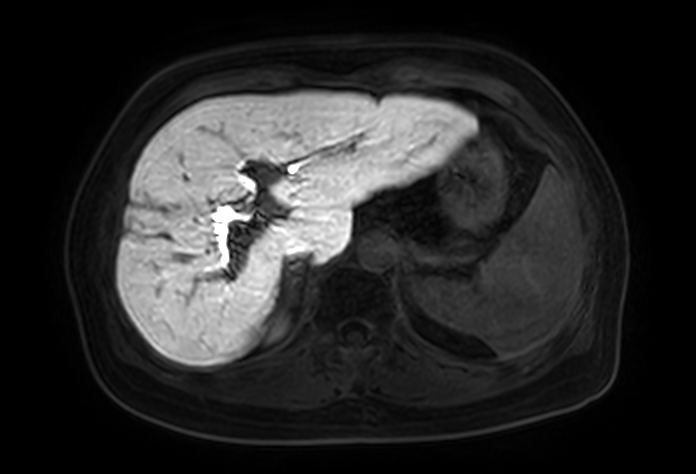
Preoperative liver MRI, hepatobiliary phase (gadoxetate), transverse slice.
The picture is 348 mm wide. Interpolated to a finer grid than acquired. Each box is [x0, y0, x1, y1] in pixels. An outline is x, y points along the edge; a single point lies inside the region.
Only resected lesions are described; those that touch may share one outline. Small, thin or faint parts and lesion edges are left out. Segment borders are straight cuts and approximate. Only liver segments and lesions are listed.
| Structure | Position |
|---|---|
| segment I (caudate lobe) | outline 302,204 345,206 351,210 349,241 321,265 310,261 311,253 284,253 272,233 |
| segment III (left lateral section, inferior) | outline 296,94 361,94 376,104 394,96 435,100 469,114 475,120 475,129 441,161 405,181 372,189 351,207 315,203 286,207 270,193 270,184 288,173 288,164 270,161 268,98 |
| segment IV (left medial section) | outline 222,96 267,98 269,161 265,155 246,157 239,170 257,182 257,191 249,201 220,201 140,155 174,116 196,102 |
| segment V (right anterior section, inferior) | outline 140,156 223,202 217,206 215,236 221,246 221,257 118,255 118,244 124,235 124,206 132,201 128,188 and outline 268,232 271,232 273,234 273,237 275,238 275,241 277,242 279,249 283,252 281,259 262,259 261,257 248,257 248,254 250,253 250,248 260,238 263,238 |
| segment VI (right posterior section, inferior) | outline 118,256 221,258 225,266 223,275 230,280 248,258 281,260 281,265 273,303 253,330 249,345 225,361 192,365 160,353 136,327 118,291 |
This slice passes through no resected lesion.